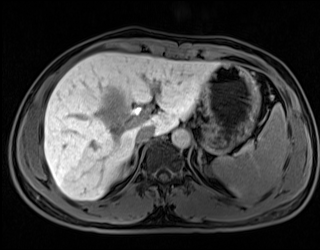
Hepatobiliary-phase MRI of the liver with Gd-EOB-DTPA, transverse slice.
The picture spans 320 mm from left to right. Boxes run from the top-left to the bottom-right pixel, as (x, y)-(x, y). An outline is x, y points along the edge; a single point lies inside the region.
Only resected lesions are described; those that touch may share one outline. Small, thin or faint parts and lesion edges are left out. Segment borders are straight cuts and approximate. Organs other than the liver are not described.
{"Couinaud segment I": "(162, 122)", "Couinaud segment III": "(181, 81)", "Couinaud segment IV": "(135, 74)", "Couinaud segment V": "(86, 105)", "Couinaud segment VI": "(83, 170)", "focal liver lesion": "(94, 85)-(130, 128); located in Couinaud segment V; measuring 44 mm on this slice; hypointense to the surrounding liver"}